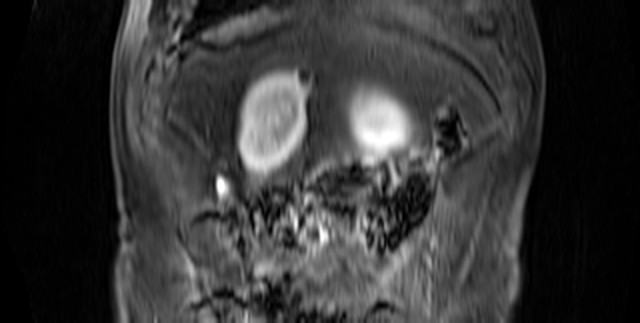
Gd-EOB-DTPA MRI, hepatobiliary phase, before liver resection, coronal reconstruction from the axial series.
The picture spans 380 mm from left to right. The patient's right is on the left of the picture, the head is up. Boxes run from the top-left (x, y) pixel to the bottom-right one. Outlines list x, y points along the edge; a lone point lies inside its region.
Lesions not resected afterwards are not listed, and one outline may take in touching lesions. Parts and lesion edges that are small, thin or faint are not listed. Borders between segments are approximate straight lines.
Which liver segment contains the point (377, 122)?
S3.
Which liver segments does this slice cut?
S3 and S4.
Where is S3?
Outline 371,91 394,101 405,117 401,139 397,145 387,145 385,150 372,150 370,145 362,145 352,129 350,107 354,97 368,96.
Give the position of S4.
Outline 298,66 311,66 313,71 305,77 309,89 303,97 299,139 276,166 255,171 240,150 242,107 250,87 272,71 291,71 294,76.
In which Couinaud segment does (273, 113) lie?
S4.